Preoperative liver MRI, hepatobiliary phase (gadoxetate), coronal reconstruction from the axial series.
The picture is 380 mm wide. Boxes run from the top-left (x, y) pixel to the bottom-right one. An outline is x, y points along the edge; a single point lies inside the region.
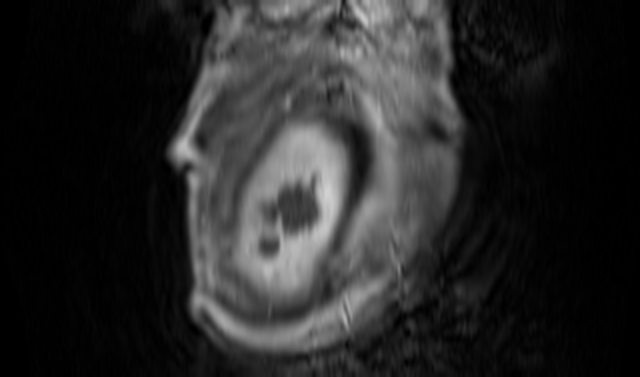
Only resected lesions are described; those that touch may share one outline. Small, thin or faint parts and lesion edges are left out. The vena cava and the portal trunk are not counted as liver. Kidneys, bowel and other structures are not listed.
{"liver": "outline 283,124 344,135 351,151 333,157 362,159 365,169 347,172 345,192 353,198 343,201 347,210 335,225 339,240 317,248 321,287 277,294 245,288 254,278 234,275 252,266 234,263 242,248 232,237 244,234 236,207 246,198 252,154 262,151 254,136 273,135", "lesion": "outline 277,183 314,183 319,189 315,195 319,216 310,235 285,235 281,230 279,263 271,270 256,251 262,225 258,222 254,201 256,206 260,206 263,194 270,194 274,200; longest diameter 57 mm here; hypointense to the surrounding liver"}